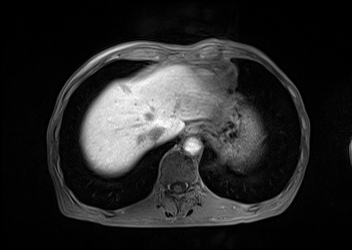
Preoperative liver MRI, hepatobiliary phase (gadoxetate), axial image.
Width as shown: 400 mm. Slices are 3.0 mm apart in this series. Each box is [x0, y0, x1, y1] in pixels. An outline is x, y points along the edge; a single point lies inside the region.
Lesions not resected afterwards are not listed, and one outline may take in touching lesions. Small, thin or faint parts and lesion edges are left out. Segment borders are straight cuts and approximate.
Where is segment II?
Outline 178,67 184,67 204,92 212,105 212,112 209,116 184,121 173,117.
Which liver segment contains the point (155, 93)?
Segment IV.
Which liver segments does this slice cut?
Segments I, II, IV, VII and VIII.
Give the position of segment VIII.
Outline 114,83 120,84 160,126 153,127 147,132 145,136 147,138 85,158 79,146 78,139 84,116 88,107 100,93 106,87.
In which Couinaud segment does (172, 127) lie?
Segment I.